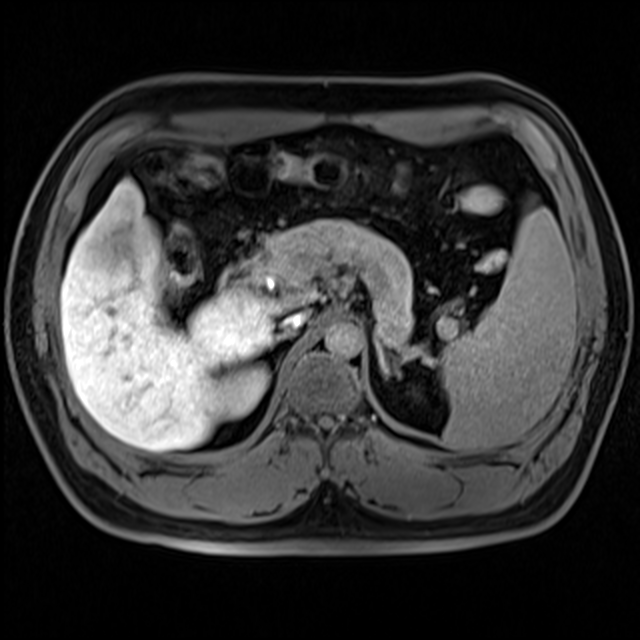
Gd-EOB-DTPA MRI, hepatobiliary phase, before liver resection, axial image.
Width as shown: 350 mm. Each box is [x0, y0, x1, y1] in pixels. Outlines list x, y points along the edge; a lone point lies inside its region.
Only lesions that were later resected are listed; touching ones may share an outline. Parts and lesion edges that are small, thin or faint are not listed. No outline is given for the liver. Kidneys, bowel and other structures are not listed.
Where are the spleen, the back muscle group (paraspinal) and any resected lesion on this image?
The spleen lies at [442, 210, 575, 449]. The right back muscle group (paraspinal) lies at [136, 444, 317, 521]. The left back muscle group (paraspinal) is seen at [334, 432, 521, 519].